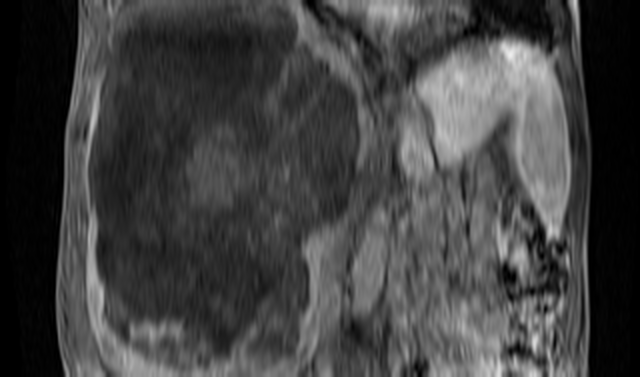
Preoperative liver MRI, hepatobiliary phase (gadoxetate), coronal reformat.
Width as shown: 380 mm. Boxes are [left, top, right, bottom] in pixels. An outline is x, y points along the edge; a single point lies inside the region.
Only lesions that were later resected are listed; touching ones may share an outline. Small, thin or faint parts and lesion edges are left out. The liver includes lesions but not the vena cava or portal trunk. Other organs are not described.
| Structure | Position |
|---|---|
| liver | outline 114,0 301,0 369,113 357,228 325,248 331,257 321,260 313,296 319,316 305,331 307,357 289,376 116,376 122,366 96,340 84,148 and outline 503,41 538,41 555,60 571,151 553,234 542,228 536,195 524,192 534,178 510,145 516,111 493,117 460,152 431,152 418,182 400,169 400,136 410,131 397,118 422,118 419,134 438,139 418,92 422,66 |
| lesion | box [88, 0, 361, 376]; 247 mm across on this slice; hypointense relative to the liver |